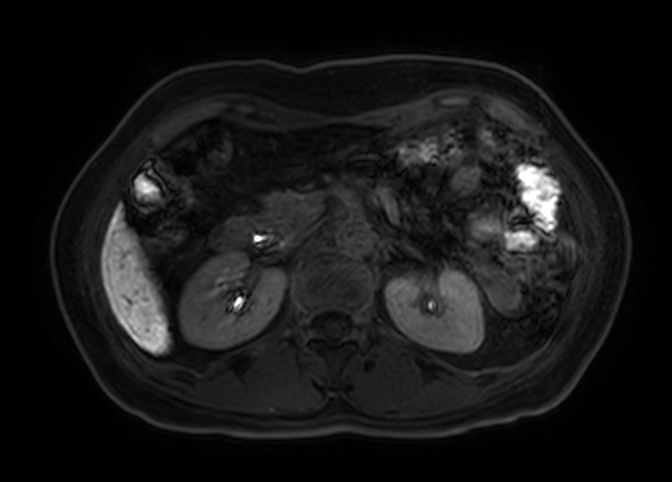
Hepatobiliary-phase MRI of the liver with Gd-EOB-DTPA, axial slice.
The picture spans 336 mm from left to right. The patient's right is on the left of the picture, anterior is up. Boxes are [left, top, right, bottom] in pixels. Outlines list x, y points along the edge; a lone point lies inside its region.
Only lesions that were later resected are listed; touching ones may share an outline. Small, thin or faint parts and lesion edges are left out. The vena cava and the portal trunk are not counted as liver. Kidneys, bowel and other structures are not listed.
The liver is seen at outline 116,208 121,210 121,219 139,248 147,283 155,292 165,322 167,335 161,351 150,351 140,345 122,325 110,303 102,273 102,250.